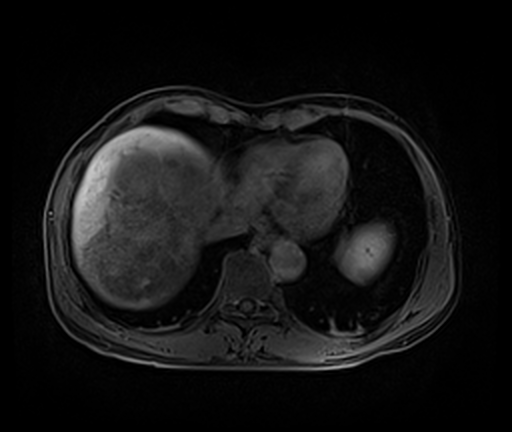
Gadoxetic acid (Gd-EOB-DTPA) enhanced liver MRI, hepatobiliary phase, axial image.
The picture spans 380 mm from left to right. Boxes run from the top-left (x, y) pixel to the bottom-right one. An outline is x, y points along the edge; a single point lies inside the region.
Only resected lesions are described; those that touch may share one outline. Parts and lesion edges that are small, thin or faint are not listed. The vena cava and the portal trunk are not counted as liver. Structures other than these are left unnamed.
The liver occupies (74, 128) to (219, 307) and (336, 224) to (389, 281). The focal liver lesion occupies (82, 146) to (219, 307), longest diameter 129 mm here, darker than the surrounding parenchyma.